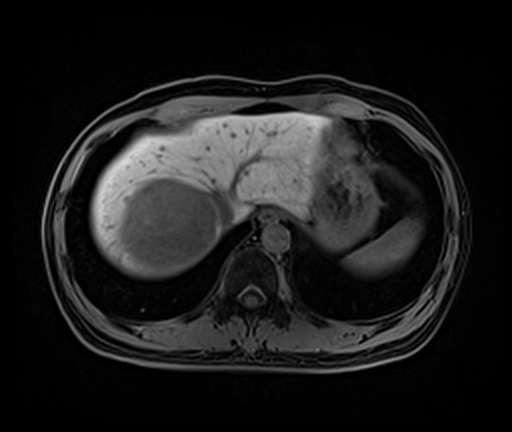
Preoperative liver MRI, hepatobiliary phase (gadoxetate), axial slice.
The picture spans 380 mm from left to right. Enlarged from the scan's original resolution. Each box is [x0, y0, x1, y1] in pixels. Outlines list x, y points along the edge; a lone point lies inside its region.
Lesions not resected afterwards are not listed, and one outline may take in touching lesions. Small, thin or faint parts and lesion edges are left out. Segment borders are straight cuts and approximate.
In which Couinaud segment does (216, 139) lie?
Segment IV.
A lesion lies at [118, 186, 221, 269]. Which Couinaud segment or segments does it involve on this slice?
Segment VII, partly also segment VIII.
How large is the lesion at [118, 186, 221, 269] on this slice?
About 80 mm.
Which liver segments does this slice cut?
Segments I, II, IV, VII and VIII.
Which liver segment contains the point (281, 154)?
Segment II.